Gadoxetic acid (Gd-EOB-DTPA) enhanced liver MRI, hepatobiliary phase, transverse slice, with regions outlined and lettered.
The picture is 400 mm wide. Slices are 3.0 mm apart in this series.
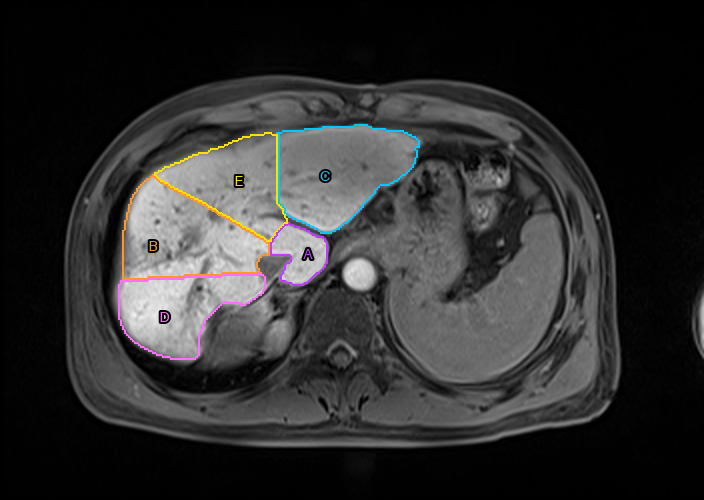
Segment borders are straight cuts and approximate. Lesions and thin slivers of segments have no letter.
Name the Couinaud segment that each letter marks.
A: Couinaud segment I
B: Couinaud segment VIII
C: Couinaud segment II
D: Couinaud segment VII
E: Couinaud segment IV